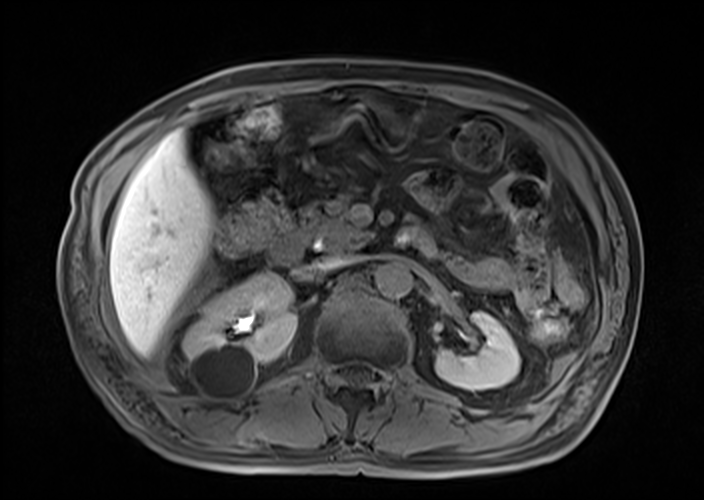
Gadoxetic acid (Gd-EOB-DTPA) enhanced liver MRI, hepatobiliary phase, axial image.
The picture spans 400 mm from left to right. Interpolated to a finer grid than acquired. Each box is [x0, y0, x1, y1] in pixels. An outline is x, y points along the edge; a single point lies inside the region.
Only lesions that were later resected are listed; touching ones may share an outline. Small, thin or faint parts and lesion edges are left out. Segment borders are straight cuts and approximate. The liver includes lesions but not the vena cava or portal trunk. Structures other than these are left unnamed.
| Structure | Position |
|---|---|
| liver | outline 172,134 181,138 185,163 205,196 209,231 195,271 165,318 153,347 142,353 128,339 116,311 110,283 110,254 120,210 134,178 158,146 |
| right back muscle group (paraspinal) | outline 292,382 303,384 312,404 323,400 337,408 343,414 341,431 324,435 321,443 311,447 259,439 255,440 255,447 250,447 235,443 208,445 186,425 186,414 247,418 266,392 |
| left back muscle group (paraspinal) | outline 388,402 439,404 466,422 519,418 527,423 515,437 483,451 456,451 456,446 448,443 418,449 417,453 384,453 356,439 354,424 360,414 385,408 |
No resected lesion lies on this slice.